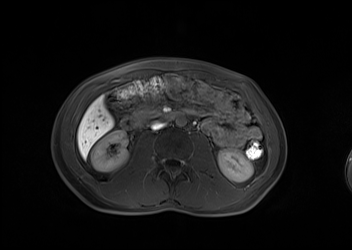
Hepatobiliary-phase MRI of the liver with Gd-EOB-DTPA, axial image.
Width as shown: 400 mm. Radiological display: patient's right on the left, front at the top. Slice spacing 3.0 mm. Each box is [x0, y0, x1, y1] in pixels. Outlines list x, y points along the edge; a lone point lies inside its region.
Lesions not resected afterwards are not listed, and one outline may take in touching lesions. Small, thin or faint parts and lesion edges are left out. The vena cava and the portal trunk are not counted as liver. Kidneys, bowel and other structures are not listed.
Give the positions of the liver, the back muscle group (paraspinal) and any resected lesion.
The liver is seen at outline 102,94 104,95 103,104 113,119 113,127 95,141 95,143 92,145 87,153 86,162 79,151 77,131 90,104. Right back muscle group (paraspinal): [98, 170, 167, 204]. The left back muscle group (paraspinal) lies at [175, 179, 242, 207].
This slice passes through no resected lesion.